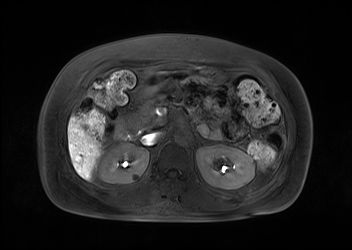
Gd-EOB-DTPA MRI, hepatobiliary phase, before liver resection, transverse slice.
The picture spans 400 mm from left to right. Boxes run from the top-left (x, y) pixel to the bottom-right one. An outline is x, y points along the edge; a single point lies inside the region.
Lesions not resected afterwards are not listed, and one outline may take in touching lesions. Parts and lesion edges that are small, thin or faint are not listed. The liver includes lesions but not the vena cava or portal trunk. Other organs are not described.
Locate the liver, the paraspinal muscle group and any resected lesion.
The liver occupies outline 71,116 74,117 74,120 89,136 91,136 99,143 99,156 92,168 90,181 82,178 77,173 70,158 67,127. Right paraspinal muscle group: (150, 193). The left paraspinal muscle group lies at (195, 197).
No lesion that was later resected is cut by this slice.